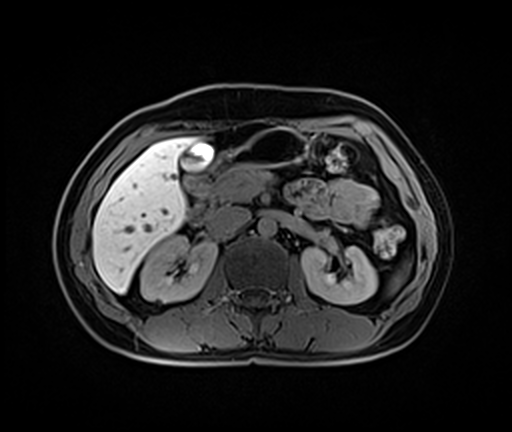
Liver MRI in the hepatobiliary phase after gadoxetic acid, transverse slice.
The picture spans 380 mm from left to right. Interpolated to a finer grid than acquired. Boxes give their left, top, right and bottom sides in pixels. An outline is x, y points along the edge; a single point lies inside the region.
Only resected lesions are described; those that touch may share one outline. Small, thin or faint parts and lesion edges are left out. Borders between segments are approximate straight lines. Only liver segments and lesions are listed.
Segment V: (146, 191). Segment VI lies at (118, 246).
No resected lesion lies on this slice.